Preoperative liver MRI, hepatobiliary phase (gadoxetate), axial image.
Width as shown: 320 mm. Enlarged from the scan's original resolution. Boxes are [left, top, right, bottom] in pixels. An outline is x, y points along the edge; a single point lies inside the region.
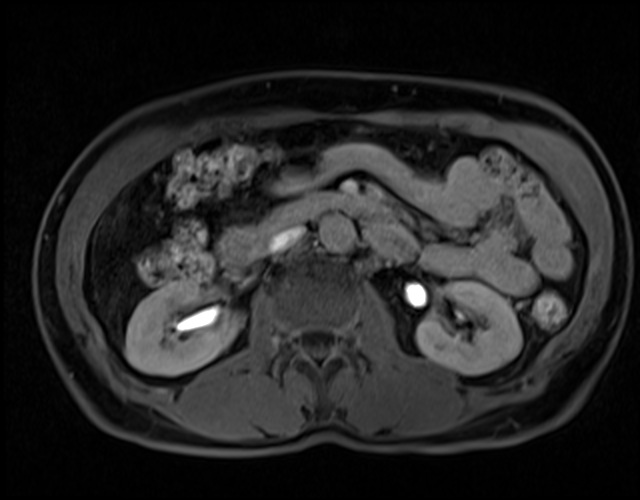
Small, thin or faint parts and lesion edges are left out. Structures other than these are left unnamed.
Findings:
- Right paraspinal muscle group (erector spinae): outline 254,374 279,378 282,384 292,374 311,376 317,382 319,411 307,414 303,431 291,437 224,437 196,429 186,419 182,404 196,386
- Left paraspinal muscle group (erector spinae): outline 344,370 366,378 376,370 391,370 447,388 463,404 461,417 453,425 429,435 406,435 395,429 376,429 366,435 350,425 348,412 332,395 332,386